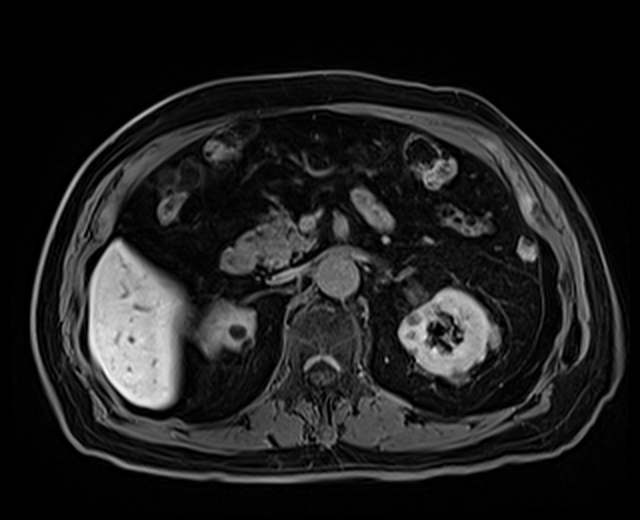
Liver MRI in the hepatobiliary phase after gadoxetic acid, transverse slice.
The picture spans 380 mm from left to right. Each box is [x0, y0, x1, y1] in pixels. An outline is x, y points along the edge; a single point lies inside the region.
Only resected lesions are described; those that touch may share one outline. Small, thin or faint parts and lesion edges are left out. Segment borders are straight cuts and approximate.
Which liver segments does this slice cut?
S5 and S6.
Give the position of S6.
Outline 90,318 183,318 183,361 175,401 159,409 142,409 118,395 92,355 88,341.
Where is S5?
Outline 114,238 121,238 142,262 177,286 183,296 183,317 90,317 92,278 106,246.
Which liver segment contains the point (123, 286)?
S5.